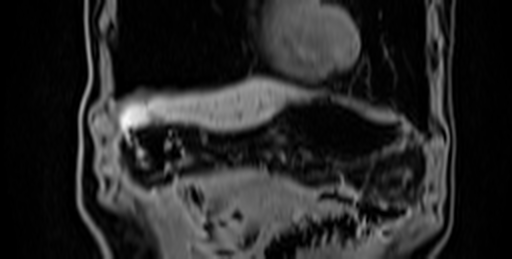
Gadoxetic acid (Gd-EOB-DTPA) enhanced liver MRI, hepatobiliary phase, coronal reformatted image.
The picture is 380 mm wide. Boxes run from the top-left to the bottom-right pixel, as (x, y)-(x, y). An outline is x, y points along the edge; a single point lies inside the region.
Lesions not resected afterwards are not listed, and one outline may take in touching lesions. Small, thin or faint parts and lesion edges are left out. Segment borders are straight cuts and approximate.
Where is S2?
Outline (251, 77) (268, 77) (271, 81) (282, 81) (285, 85) (294, 85) (297, 89) (308, 89) (313, 95) (308, 100) (289, 100) (278, 109) (188, 108) (196, 93) (228, 89) (231, 85) (238, 85).
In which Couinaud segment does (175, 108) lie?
S4.
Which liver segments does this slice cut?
S2, S3 and S4.
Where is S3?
Outline (191, 109) (276, 109) (277, 112) (273, 112) (267, 120) (261, 120) (259, 124) (251, 124) (249, 128) (206, 128) (204, 124) (188, 120).
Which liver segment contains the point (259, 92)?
S2.